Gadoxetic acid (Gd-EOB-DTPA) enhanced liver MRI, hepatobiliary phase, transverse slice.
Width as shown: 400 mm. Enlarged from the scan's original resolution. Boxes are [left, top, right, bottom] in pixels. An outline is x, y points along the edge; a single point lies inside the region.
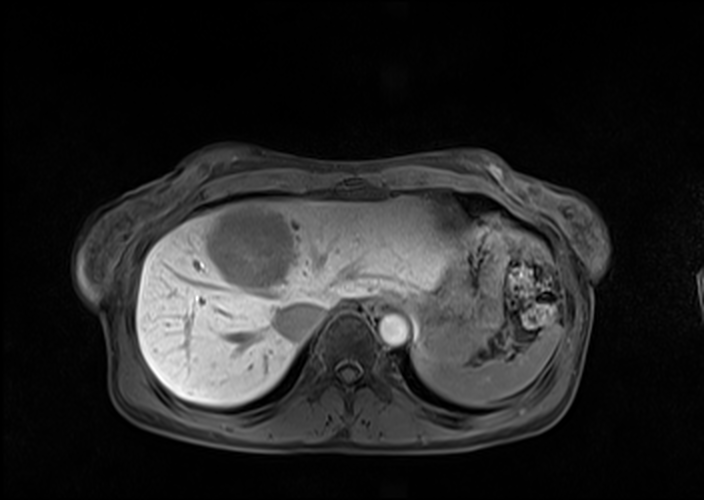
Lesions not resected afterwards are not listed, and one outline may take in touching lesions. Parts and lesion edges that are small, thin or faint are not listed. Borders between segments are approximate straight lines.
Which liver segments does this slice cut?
Segments I, II, IV, VII and VIII.
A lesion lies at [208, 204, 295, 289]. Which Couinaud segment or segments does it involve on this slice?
Segment IV.
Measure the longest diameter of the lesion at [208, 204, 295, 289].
About 52 mm.
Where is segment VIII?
Outline 140,272 297,301 278,315 265,333 152,371 142,355 136,331.
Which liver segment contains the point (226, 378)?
Segment VII.
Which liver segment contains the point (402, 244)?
Segment II.
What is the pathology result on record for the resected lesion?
Hepatocellular carcinoma.